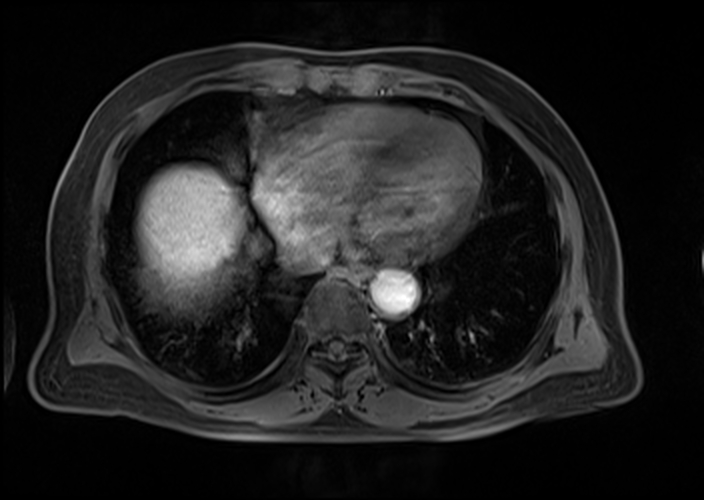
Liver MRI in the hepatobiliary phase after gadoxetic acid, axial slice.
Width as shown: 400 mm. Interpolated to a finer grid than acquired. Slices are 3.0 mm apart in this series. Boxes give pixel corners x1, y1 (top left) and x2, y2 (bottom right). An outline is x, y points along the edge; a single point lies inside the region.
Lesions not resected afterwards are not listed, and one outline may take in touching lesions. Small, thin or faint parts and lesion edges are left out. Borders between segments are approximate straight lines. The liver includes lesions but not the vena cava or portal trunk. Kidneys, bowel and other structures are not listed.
{"liver": "outline 168,166 195,166 215,172 231,186 239,204 241,245 235,254 235,269 225,291 197,309 176,309 160,301 140,275 136,263 138,202 148,182 153,182"}